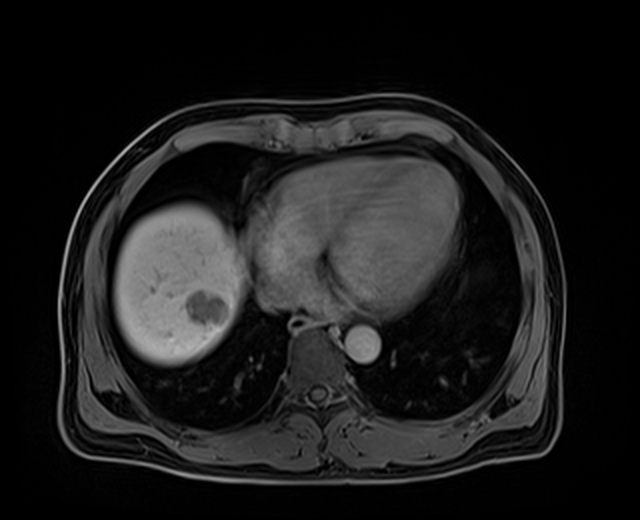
Preoperative liver MRI, hepatobiliary phase (gadoxetate), axial slice.
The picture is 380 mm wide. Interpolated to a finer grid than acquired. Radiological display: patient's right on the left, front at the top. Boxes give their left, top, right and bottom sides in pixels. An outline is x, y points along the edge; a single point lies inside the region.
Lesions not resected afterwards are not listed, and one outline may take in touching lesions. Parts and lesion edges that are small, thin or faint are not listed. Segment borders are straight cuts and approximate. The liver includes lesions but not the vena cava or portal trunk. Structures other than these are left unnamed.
{"liver": "left=114, top=206, right=239, bottom=361", "lesion": "left=184, top=288, right=231, bottom=331; in S8 with extension into S7; longest diameter 30 mm here; hypointense relative to the liver"}